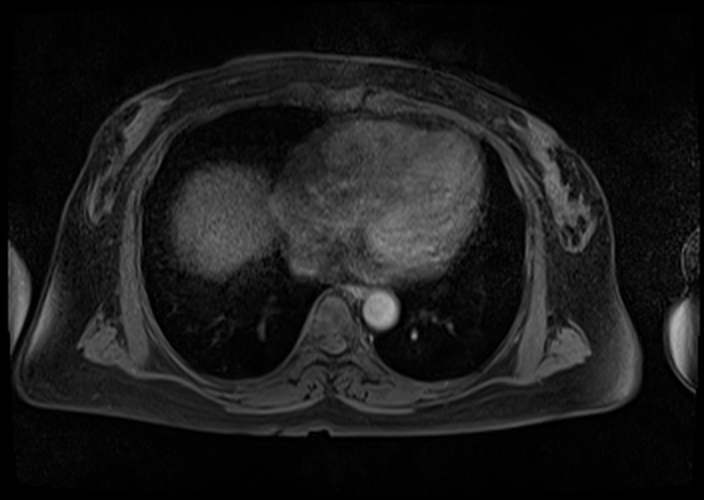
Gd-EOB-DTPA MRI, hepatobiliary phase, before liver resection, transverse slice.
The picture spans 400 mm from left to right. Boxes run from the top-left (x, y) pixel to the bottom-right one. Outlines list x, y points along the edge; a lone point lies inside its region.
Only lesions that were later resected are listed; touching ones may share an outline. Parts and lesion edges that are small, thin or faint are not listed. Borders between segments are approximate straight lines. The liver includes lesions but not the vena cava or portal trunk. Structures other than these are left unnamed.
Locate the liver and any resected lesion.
The liver lies at outline 220,170 235,174 243,182 257,202 259,215 257,233 247,251 225,269 210,269 178,237 178,216 194,178.
No lesion that was later resected is cut by this slice.